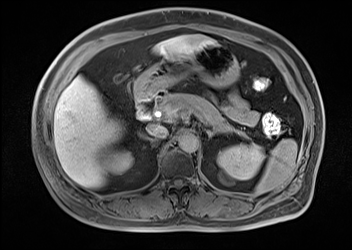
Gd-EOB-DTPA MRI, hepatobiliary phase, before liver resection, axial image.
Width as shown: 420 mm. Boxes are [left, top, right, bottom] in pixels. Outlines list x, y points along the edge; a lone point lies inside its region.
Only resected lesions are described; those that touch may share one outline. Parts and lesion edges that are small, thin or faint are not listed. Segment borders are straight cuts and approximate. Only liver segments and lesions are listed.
Segment III: outline 188,34 205,35 217,41 218,46 207,46 188,55 165,55 153,52 153,47 159,42. Segment V occupies outline 78,76 80,76 95,88 104,114 114,121 117,129 54,135 54,116 57,103 63,92. Segment VI is seen at outline 115,130 117,130 116,135 103,146 95,156 96,164 103,179 101,184 85,187 78,183 62,166 55,146 55,136.
No resected lesion lies on this slice.